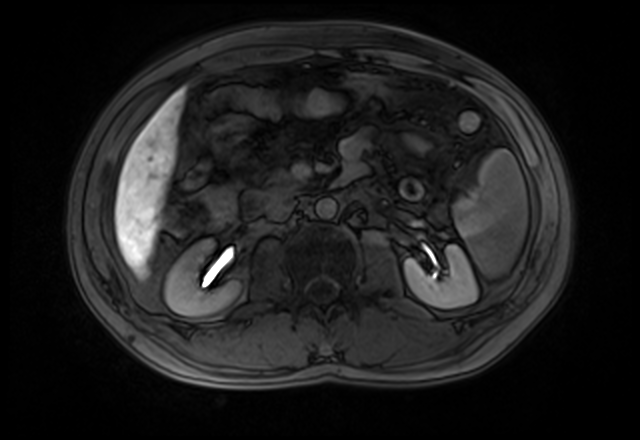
Liver MRI in the hepatobiliary phase after gadoxetic acid, transverse slice.
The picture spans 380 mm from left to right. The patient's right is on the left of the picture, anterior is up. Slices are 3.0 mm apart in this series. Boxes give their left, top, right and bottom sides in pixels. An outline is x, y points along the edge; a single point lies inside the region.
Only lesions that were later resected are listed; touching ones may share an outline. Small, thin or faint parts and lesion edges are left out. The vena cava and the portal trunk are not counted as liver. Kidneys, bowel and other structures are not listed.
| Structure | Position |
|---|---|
| liver | outline (176, 92) (181, 92) (181, 107) (175, 126) (173, 165) (153, 216) (155, 233) (149, 255) (145, 258) (145, 273) (140, 275) (126, 261) (118, 241) (118, 188) (134, 142) (162, 104) |
| spleen | outline (496, 150) (511, 152) (525, 178) (525, 231) (521, 247) (507, 271) (499, 277) (488, 277) (472, 257) (452, 219) (452, 204) (456, 198) (475, 198) (478, 195) (478, 172) (486, 158) |
| right back muscle group (paraspinal) | outline (270, 316) (289, 316) (296, 328) (304, 320) (315, 320) (323, 328) (323, 345) (307, 356) (307, 367) (226, 367) (198, 357) (192, 349) (190, 338) (194, 337) (194, 332) (243, 326) (244, 322) (249, 326) (250, 322) |
| left back muscle group (paraspinal) | outline (364, 310) (377, 310) (380, 316) (406, 320) (445, 322) (455, 332) (455, 339) (449, 349) (436, 353) (431, 359) (412, 361) (411, 365) (358, 367) (346, 359) (345, 351) (336, 349) (334, 328) (340, 318) (357, 322) |
This slice passes through no resected lesion.